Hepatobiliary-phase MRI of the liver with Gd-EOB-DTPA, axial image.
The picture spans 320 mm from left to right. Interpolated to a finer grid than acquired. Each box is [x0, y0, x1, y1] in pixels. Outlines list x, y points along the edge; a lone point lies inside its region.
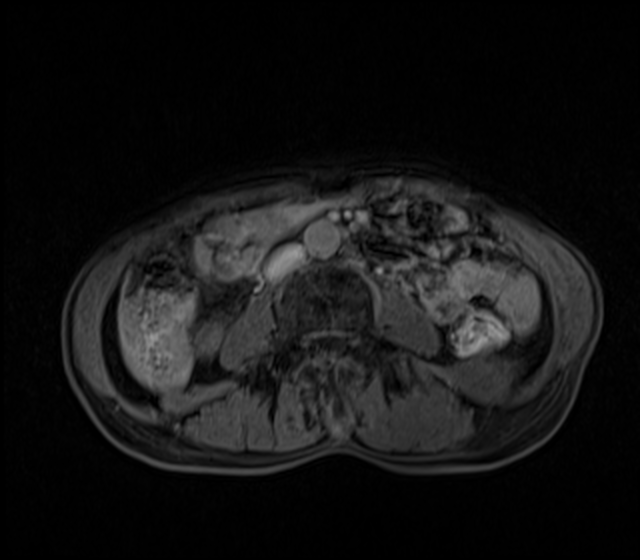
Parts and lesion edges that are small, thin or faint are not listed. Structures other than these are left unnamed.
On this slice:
- Right paraspinal muscle group: outline 282,384 299,390 303,421 310,430 321,430 319,439 287,449 236,449 194,443 184,429 204,410 227,404 236,392 243,394 250,388 269,394 267,415 273,418 278,411
- Left paraspinal muscle group: outline 374,382 381,386 384,406 390,403 390,394 414,388 441,390 455,406 457,415 471,424 471,433 449,447 431,449 378,447 366,441 358,433 362,417 358,400 366,386